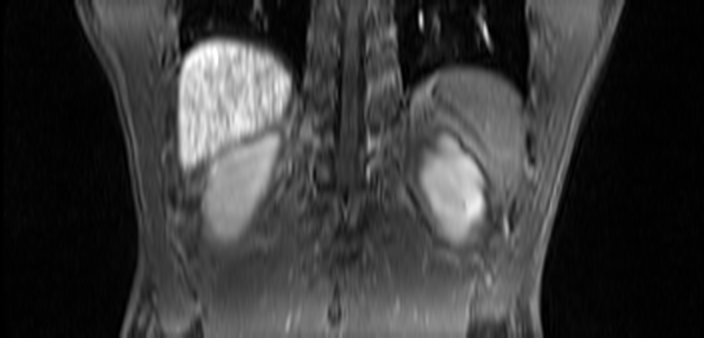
Preoperative liver MRI, hepatobiliary phase (gadoxetate), coronal reformat.
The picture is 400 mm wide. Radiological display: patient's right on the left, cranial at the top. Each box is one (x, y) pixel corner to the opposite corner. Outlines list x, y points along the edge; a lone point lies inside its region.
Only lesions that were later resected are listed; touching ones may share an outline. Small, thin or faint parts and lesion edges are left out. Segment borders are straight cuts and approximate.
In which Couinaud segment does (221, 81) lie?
S7.
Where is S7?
Outline 201,42 242,42 245,48 255,48 257,53 270,53 281,64 289,80 287,98 279,114 262,121 180,120 180,75 188,54.
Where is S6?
Outline 180,121 260,121 261,125 255,126 246,136 237,136 234,142 222,142 220,147 213,147 199,159 196,168 181,168.
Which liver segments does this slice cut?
S6 and S7.